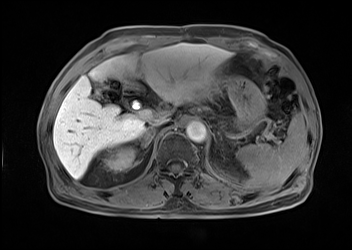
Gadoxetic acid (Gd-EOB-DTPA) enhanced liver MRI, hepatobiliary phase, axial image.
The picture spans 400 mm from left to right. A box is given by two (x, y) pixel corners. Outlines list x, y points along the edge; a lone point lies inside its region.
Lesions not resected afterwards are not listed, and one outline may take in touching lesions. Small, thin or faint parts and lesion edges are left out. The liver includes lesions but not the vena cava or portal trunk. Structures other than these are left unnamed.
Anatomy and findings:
- Liver: outline (82, 76) (87, 77) (89, 81) (88, 97) (91, 100) (97, 101) (102, 106) (117, 105) (120, 108) (120, 111) (116, 115) (118, 119) (122, 114) (132, 114) (145, 123) (146, 130) (131, 140) (97, 152) (87, 165) (83, 175) (79, 179) (74, 179) (56, 153) (53, 145) (53, 128) (66, 95) and outline (178, 43) (208, 44) (234, 53) (233, 56) (225, 59) (216, 68) (213, 83) (201, 100) (176, 106) (161, 97) (143, 79) (118, 77) (114, 74) (108, 75) (102, 81) (94, 81) (88, 75) (88, 72) (100, 63) (112, 57) (116, 57) (117, 55) (129, 53) (143, 54) (156, 49) (176, 45)
- Spleen: outline (297, 115) (303, 119) (303, 147) (291, 170) (279, 180) (254, 180) (248, 169) (238, 158) (240, 150) (250, 145) (258, 148) (273, 148) (283, 143) (288, 137) (290, 124)